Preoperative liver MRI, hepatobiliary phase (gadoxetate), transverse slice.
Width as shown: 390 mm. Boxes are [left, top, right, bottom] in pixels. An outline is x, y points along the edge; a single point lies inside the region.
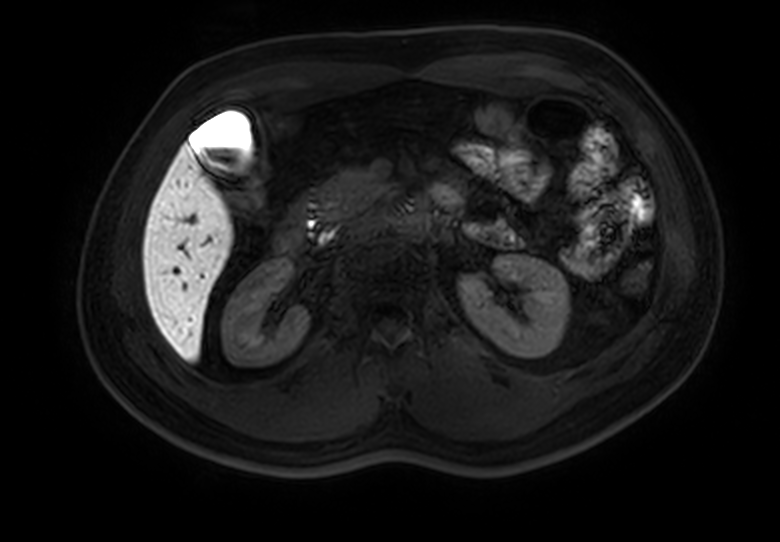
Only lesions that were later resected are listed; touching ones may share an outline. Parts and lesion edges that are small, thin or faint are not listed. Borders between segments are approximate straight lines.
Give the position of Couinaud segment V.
Outline 182,146 189,146 199,173 209,180 229,218 225,263 215,281 144,291 142,236 150,200.
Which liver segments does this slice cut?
Couinaud segments V and VI.
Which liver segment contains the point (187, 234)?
Couinaud segment V.